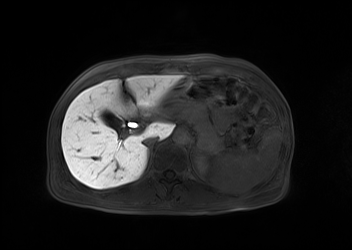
Liver MRI in the hepatobiliary phase after gadoxetic acid, axial image.
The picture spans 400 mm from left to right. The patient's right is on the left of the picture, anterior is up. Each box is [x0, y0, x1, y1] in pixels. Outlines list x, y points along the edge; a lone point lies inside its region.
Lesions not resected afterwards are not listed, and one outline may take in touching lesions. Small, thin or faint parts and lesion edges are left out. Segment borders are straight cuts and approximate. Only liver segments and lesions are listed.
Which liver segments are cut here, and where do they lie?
Segment I (caudate lobe) occupies outline 153,122 172,123 175,124 175,126 168,136 163,139 160,139 158,135 142,138 142,134 146,127. Segment III (left lateral section, inferior) is seen at outline 135,75 183,75 184,77 170,86 155,105 138,106 134,94 126,84 126,79. Segment IV (left medial section) is seen at outline 109,79 118,79 117,94 119,109 117,111 111,111 108,109 103,109 101,111 81,94 82,91. Segment V (right anterior section, inferior): outline 80,93 101,112 101,117 104,123 117,133 119,143 122,143 128,136 135,134 141,135 142,145 98,155 66,160 61,143 63,122 69,105. Segment VI (right posterior section, inferior) occupies outline 143,145 146,148 145,168 136,179 115,187 92,188 72,174 66,161 113,153.
No resected lesion lies on this slice.